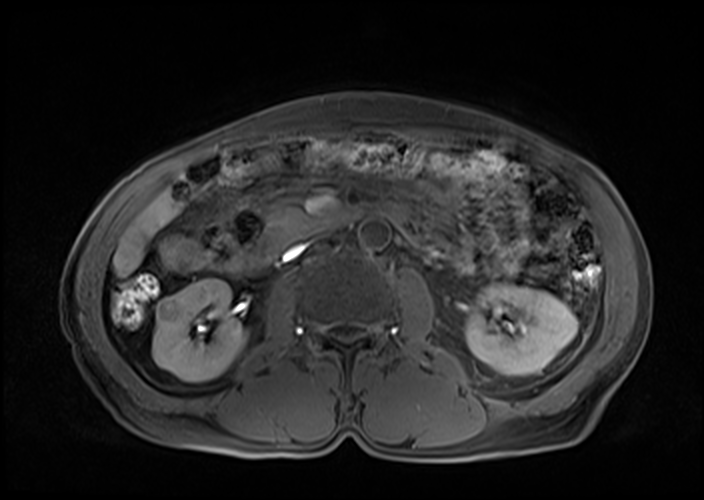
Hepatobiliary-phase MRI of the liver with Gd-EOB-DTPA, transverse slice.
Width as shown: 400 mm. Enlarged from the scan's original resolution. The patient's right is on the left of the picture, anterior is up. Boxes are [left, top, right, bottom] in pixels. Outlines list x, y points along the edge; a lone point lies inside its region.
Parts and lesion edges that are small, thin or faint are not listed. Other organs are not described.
The right paraspinal muscle group lies at outline 282,362 291,362 302,372 309,372 316,362 329,362 335,368 337,393 331,431 315,439 292,437 289,441 260,441 228,429 220,419 224,400 239,394 250,382 267,376. The left paraspinal muscle group occupies outline 372,356 385,358 384,376 407,362 457,386 460,398 473,396 483,408 481,427 463,441 439,445 422,445 415,437 401,443 374,437 364,423 364,400 356,383 358,366.